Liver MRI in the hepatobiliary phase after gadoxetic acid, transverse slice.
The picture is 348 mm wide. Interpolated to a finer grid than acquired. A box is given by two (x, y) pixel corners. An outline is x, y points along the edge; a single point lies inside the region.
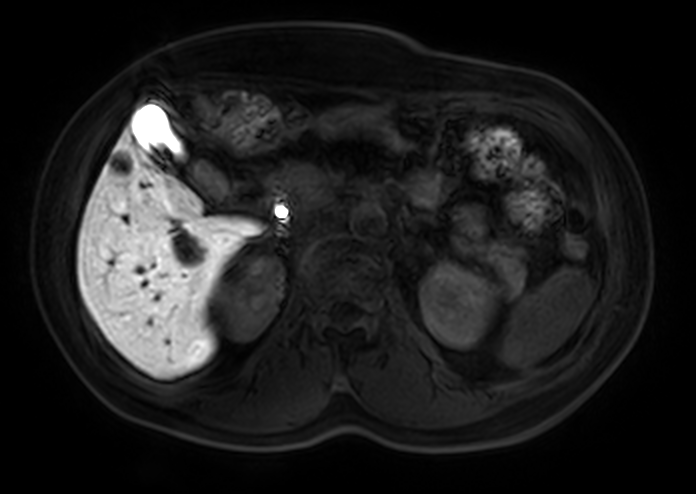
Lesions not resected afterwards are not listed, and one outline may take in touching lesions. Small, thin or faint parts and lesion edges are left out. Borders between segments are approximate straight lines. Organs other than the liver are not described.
S5 is seen at outline (128, 126) (131, 137) (154, 166) (193, 190) (202, 216) (243, 218) (259, 224) (267, 233) (256, 235) (233, 251) (82, 293) (76, 281) (76, 248) (84, 206) (90, 190) (106, 169) (108, 154). S6 lies at outline (240, 248) (211, 282) (207, 315) (215, 326) (217, 345) (211, 359) (195, 371) (171, 379) (150, 377) (114, 353) (88, 313) (84, 292). The hepatic lesion is seen at outline (120, 144) (127, 144) (135, 150) (139, 158) (139, 167) (131, 177) (116, 181) (106, 171) (106, 158), lying in S5, longest diameter 20 mm here.